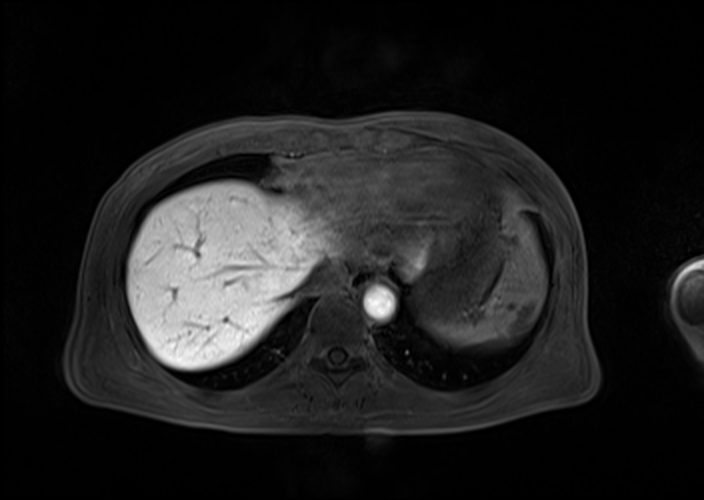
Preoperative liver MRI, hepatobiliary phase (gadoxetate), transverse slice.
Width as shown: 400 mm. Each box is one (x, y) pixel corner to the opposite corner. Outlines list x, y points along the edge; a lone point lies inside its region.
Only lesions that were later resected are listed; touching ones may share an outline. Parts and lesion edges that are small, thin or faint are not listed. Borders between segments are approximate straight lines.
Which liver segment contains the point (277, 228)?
Segment IV (left medial section).
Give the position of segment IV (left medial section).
Outline 218,182 243,184 274,204 289,206 315,244 315,263 311,269 306,271 164,199 196,186.
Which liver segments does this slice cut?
Segments II, IV, VII and VIII.
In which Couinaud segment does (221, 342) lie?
Segment VII (right posterior section, superior).